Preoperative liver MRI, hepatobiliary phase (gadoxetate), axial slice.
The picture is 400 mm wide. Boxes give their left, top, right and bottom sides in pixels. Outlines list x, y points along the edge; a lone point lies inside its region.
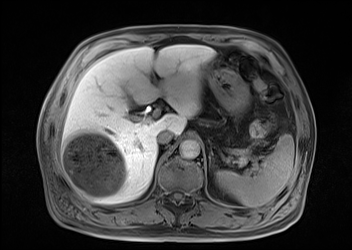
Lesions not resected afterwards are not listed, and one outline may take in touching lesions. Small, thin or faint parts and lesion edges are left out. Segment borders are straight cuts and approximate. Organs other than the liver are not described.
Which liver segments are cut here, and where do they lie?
Segment I (caudate lobe): outline (169, 113) (178, 114) (186, 120) (185, 125) (179, 134) (175, 134) (166, 129) (158, 132) (154, 126) (155, 122). Segment III (left lateral section, inferior) is seen at outline (173, 45) (201, 45) (214, 51) (214, 54) (209, 59) (204, 61) (198, 68) (198, 108) (187, 118) (177, 113) (162, 94) (159, 96) (158, 86) (161, 85) (163, 79) (156, 71) (155, 59) (157, 58) (159, 52) (163, 48). Segment IV (left medial section) lies at outline (141, 47) (147, 47) (152, 50) (155, 62) (155, 70) (153, 69) (150, 72) (149, 80) (153, 85) (157, 86) (158, 96) (147, 103) (138, 103) (130, 96) (101, 62) (103, 59) (113, 53). Segment V (right anterior section, inferior) is seen at outline (100, 61) (129, 95) (126, 95) (126, 118) (134, 124) (153, 124) (157, 132) (155, 140) (62, 140) (69, 107) (77, 87) (88, 71). Segment VI (right posterior section, inferior) lies at outline (62, 141) (155, 141) (156, 155) (150, 179) (143, 191) (131, 199) (102, 203) (88, 201) (78, 193) (64, 171) (61, 160). The hepatic lesion occupies outline (83, 131) (109, 135) (127, 161) (126, 182) (124, 187) (114, 195) (102, 198) (92, 197) (76, 188) (71, 183) (70, 177) (64, 171) (62, 153) (66, 142) (74, 133), lying in segment VI, partly also segment V, measuring 85 mm on this slice, darker than the surrounding parenchyma.